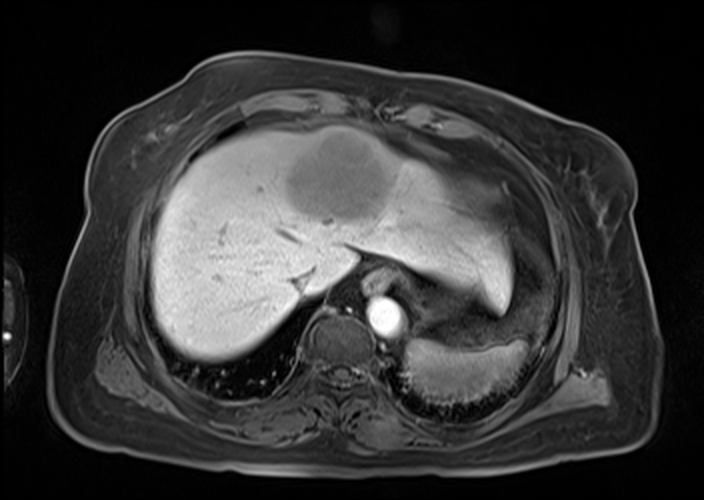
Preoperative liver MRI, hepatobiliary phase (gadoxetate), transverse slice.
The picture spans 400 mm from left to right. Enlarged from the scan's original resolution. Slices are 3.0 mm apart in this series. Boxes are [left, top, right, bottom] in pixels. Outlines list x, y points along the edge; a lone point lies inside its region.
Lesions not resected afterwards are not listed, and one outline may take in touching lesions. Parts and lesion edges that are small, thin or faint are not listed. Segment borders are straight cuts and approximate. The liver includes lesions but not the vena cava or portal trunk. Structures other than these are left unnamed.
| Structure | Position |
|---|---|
| liver | [152, 126, 511, 357] |
| spleen | [406, 342, 521, 393] |
| hepatic lesion | [288, 126, 395, 223]; in Couinaud segment II, extending into Couinaud segment IV; 62 mm across on this slice; darker than the surrounding parenchyma |